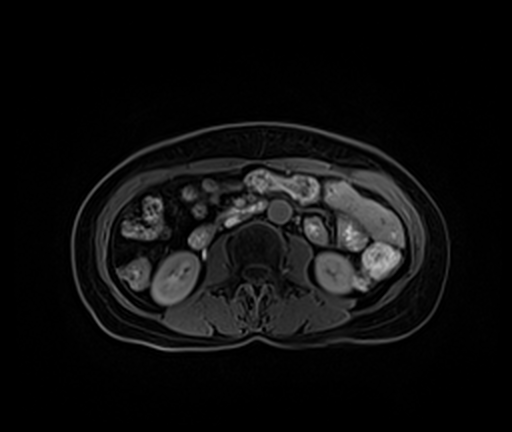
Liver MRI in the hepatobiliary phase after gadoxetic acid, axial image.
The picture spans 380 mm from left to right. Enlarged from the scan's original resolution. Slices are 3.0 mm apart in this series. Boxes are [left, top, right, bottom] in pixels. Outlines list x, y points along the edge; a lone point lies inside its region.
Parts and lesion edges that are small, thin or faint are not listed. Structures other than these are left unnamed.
The right back muscle group (paraspinal) lies at [164, 294, 245, 335]. Left back muscle group (paraspinal): [266, 296, 349, 333].